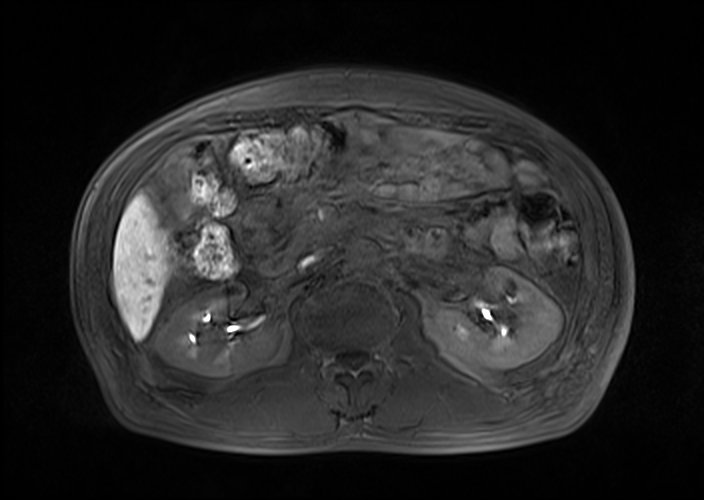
Liver MRI in the hepatobiliary phase after gadoxetic acid, axial image.
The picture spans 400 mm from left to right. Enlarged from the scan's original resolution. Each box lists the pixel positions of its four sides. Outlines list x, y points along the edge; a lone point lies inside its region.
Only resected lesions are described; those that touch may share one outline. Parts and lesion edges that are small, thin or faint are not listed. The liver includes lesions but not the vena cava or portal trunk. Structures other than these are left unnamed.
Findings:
- Liver: left=114, top=198, right=167, bottom=337
- Right back muscle group (paraspinal): (261, 411)
- Left back muscle group (paraspinal): (413, 404)
No lesion that was later resected is cut by this slice.